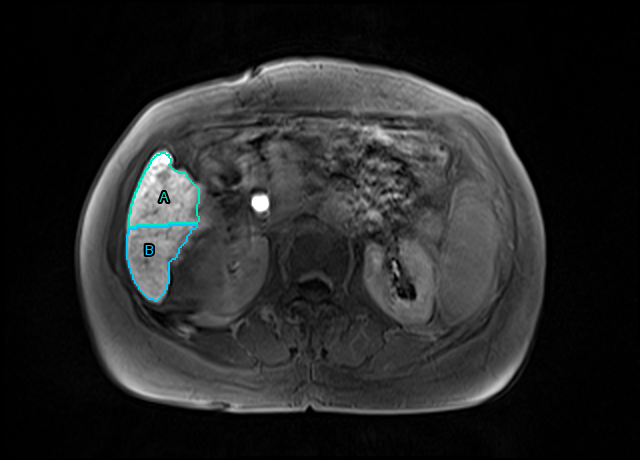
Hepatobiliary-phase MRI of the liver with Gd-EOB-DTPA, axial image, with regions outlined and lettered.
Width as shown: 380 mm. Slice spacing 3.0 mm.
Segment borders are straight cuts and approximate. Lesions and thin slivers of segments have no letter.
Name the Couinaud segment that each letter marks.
A: segment 5
B: segment 6